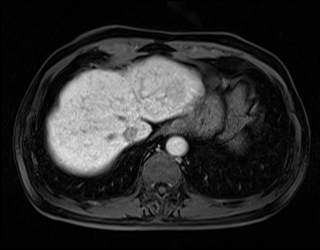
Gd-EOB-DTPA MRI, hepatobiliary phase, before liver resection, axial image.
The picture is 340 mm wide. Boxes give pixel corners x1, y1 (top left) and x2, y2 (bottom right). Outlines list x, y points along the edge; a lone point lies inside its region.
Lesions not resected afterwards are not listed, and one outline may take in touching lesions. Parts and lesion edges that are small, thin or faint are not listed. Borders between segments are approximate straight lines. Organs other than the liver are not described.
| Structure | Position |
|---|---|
| segment I | (143, 128) |
| segment II | (166, 89) |
| segment IV | (118, 91) |
| segment VII | (89, 156) |
| segment VIII | (78, 117) |